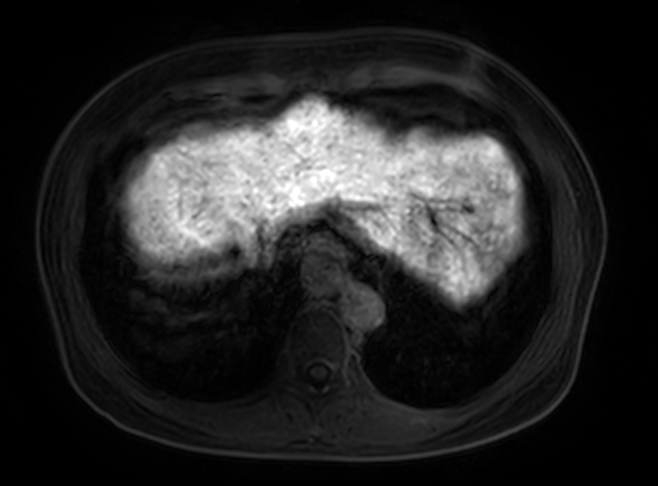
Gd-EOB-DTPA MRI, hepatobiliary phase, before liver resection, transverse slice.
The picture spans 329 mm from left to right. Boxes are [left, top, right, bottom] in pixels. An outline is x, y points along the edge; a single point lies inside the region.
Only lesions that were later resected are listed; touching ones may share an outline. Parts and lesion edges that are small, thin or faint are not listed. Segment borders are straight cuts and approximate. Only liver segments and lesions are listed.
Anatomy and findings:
- Couinaud segment II: outline 308,96 369,112 390,136 437,128 456,138 485,132 503,144 519,174 521,229 489,293 450,299 399,257 358,241 323,215 288,223 264,124
- Couinaud segment IV: outline 254,124 263,124 265,128 279,201 287,220 281,237 271,247 142,153 178,132 215,132
- Couinaud segment VII: outline 266,248 269,249 259,255 193,277 172,277 144,271
- Couinaud segment VIII: outline 140,154 269,247 140,269 126,251 118,221 118,190 130,164
This slice passes through no resected lesion.